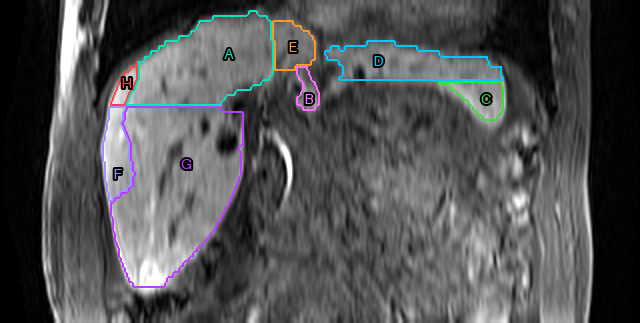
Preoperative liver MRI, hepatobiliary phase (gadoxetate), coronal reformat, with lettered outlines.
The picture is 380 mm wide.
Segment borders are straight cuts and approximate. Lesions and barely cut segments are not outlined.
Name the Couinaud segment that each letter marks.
A: Couinaud segment VIII
B: Couinaud segment I
C: Couinaud segment III
D: Couinaud segment II
E: Couinaud segment IV
F: Couinaud segment VI
G: Couinaud segment V
H: Couinaud segment VII